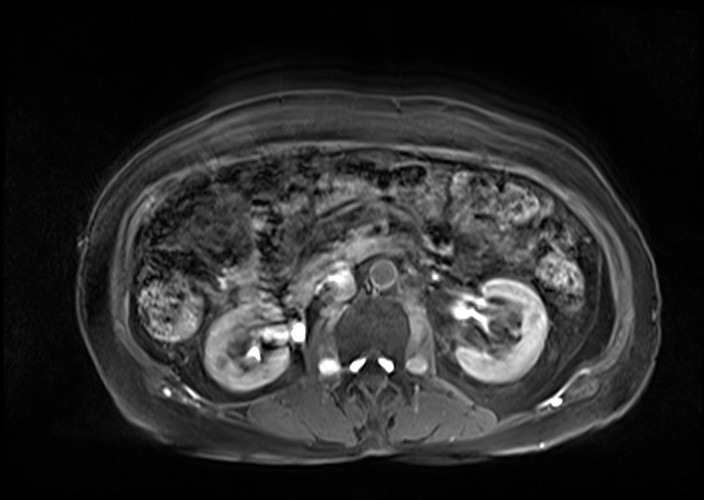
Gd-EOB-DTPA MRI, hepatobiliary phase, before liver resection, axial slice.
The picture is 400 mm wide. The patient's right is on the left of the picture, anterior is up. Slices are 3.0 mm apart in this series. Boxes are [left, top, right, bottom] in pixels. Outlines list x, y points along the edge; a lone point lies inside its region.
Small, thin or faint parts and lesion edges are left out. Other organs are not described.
Right paraspinal muscle group (erector spinae): outline 310,388 329,394 340,408 348,396 355,396 365,408 365,419 355,428 353,443 286,435 256,423 250,415 252,404 260,398 281,398. The left paraspinal muscle group (erector spinae) lies at outline 422,390 445,394 472,406 483,406 493,412 495,423 487,431 471,437 394,439 390,435 394,418 384,411 384,404 390,398 403,396 405,405 411,408 414,396.